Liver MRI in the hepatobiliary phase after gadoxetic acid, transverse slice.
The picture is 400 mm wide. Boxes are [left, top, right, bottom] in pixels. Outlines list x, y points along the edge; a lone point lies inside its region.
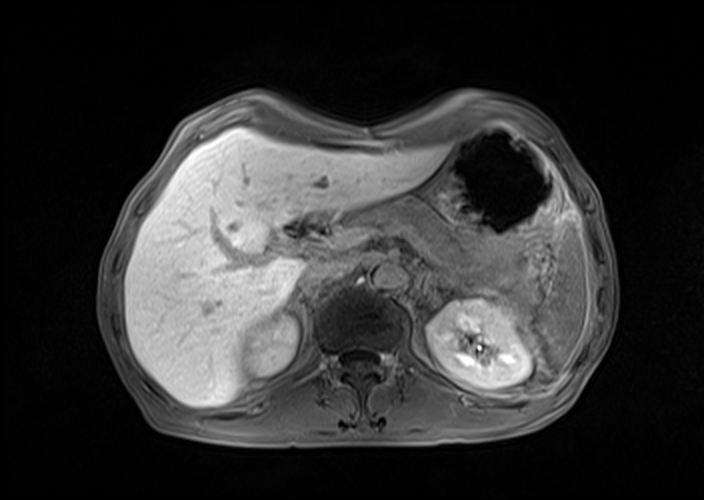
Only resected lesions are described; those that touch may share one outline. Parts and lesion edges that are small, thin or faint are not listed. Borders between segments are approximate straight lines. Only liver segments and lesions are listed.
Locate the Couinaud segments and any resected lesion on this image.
Segment III: outline 456,140 455,149 435,173 415,189 343,213 310,213 312,146 326,152 383,154. Segment IV lies at outline 232,128 255,128 288,144 309,146 309,217 283,227 266,227 260,221 236,162 232,161 220,135. Segment V: outline 216,136 223,138 247,197 265,226 261,261 267,264 278,258 303,260 295,285 128,325 124,286 140,224 154,209 170,176 198,146. Segment VI occupies outline 288,286 293,286 291,297 239,338 241,389 233,401 223,405 192,407 174,399 136,359 130,347 128,326 132,324.
No lesion that was later resected is cut by this slice.